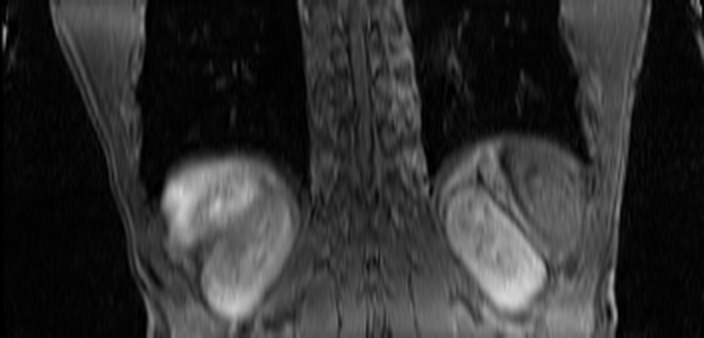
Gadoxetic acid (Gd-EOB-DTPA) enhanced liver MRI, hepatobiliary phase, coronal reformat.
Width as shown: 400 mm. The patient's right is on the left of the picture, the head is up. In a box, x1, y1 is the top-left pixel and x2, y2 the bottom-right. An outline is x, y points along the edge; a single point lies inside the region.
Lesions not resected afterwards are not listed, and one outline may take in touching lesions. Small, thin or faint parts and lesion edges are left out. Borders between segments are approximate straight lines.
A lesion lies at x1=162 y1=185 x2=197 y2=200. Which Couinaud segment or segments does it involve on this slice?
Segment VI.
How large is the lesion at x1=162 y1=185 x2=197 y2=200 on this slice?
About 21 mm.
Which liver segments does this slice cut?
Segments VI and VII.
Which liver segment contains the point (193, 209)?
Segment VI.